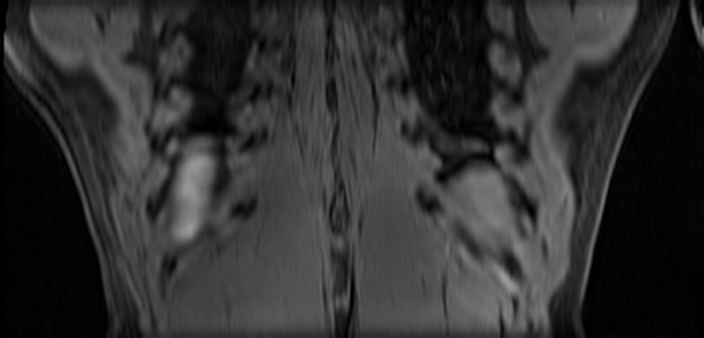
Gd-EOB-DTPA MRI, hepatobiliary phase, before liver resection, coronal reconstruction from the axial series.
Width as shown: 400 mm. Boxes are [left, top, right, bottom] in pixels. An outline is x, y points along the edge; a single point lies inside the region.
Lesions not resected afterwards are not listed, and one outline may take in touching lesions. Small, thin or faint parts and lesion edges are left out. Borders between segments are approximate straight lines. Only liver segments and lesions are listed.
{"segment 6": "(193, 172)"}